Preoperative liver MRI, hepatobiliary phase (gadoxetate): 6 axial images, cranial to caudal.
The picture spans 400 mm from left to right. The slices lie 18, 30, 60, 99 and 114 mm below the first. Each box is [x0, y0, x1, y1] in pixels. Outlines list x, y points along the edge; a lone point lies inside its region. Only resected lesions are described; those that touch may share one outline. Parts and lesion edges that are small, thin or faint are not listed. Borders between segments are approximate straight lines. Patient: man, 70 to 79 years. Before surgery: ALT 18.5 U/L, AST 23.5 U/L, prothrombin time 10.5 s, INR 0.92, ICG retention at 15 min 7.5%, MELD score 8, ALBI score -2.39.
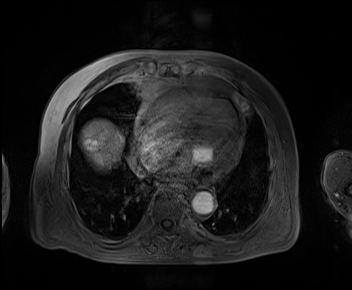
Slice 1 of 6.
Shows segment VIII. Hepatic lesion at [82, 119, 122, 167], in segment VIII, longest diameter 57 mm here.
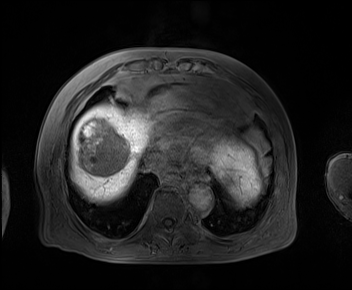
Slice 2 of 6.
Shows segments II, IV, VII and VIII. Hepatic lesion at [77, 116, 130, 178], in segment VIII, longest diameter 73 mm here, hypointense to the surrounding liver.
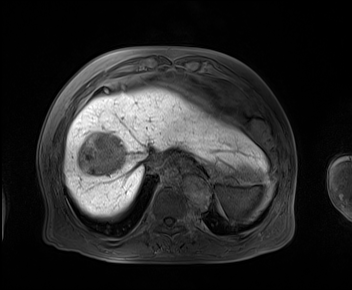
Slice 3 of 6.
Shows segments II, IV, VII and VIII. Hepatic lesion at [77, 132, 126, 176], in segment VIII, longest diameter 60 mm here, hypointense relative to the liver.
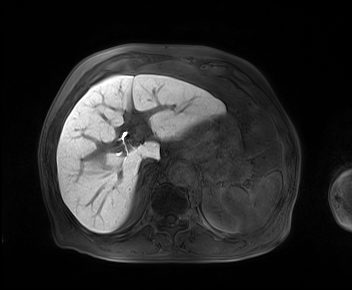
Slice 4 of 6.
Shows segments I, III, IV, VII and VIII. Hepatic lesion at [89, 148, 106, 163], lying in segment VIII, longest diameter 20 mm here, hypointense relative to the liver.
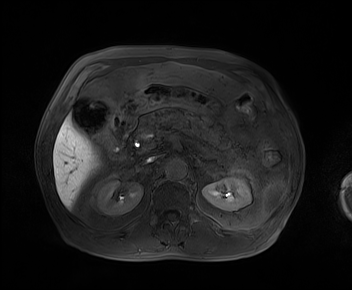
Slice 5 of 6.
Shows segments V and VI.
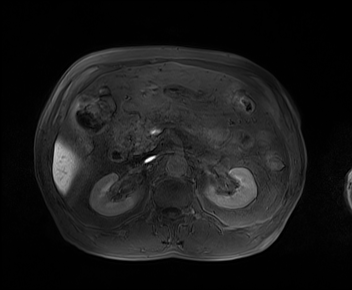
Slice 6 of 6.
Shows the liver.
Impression: hepatic lesion in segment VIII, up to 73 mm across; later resected. Pathology after resection: hepatocellular carcinoma.
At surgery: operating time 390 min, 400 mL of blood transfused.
No post-hepatectomy liver failure of grade B or C was recorded.